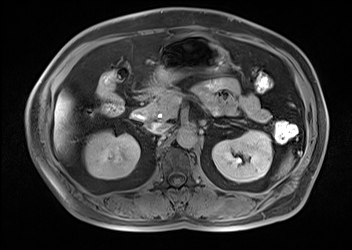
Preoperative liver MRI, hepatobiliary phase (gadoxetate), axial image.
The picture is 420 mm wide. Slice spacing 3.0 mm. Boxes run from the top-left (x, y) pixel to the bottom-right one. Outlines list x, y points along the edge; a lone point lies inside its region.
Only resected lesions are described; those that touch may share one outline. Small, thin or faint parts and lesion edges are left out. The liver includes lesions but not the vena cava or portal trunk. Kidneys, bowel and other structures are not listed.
{"liver": "(54, 93) to (71, 148)", "spleen": "(280, 155) to (291, 173)", "right paraspinal muscle group": "(107, 192) to (176, 218)", "left paraspinal muscle group": "(182, 189) to (254, 219)"}
This slice passes through no resected lesion.